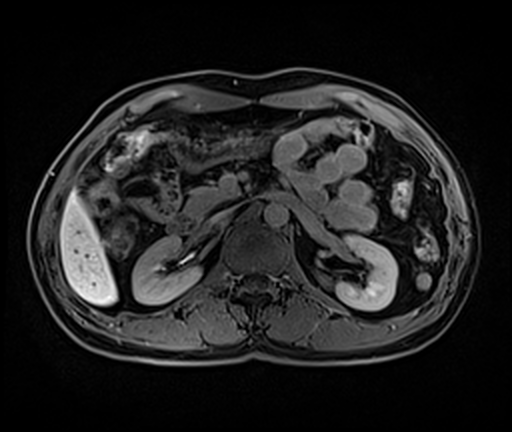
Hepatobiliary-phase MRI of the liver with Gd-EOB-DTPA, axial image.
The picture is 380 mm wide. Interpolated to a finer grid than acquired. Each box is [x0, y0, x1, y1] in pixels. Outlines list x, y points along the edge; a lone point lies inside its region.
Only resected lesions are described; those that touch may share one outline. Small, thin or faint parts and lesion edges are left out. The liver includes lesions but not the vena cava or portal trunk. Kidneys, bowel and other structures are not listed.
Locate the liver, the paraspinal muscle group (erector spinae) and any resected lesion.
The liver occupies [60, 194, 117, 305]. The right paraspinal muscle group (erector spinae) occupies [124, 298, 247, 347]. The left paraspinal muscle group (erector spinae) occupies [258, 298, 381, 347].
No resected lesion lies on this slice.